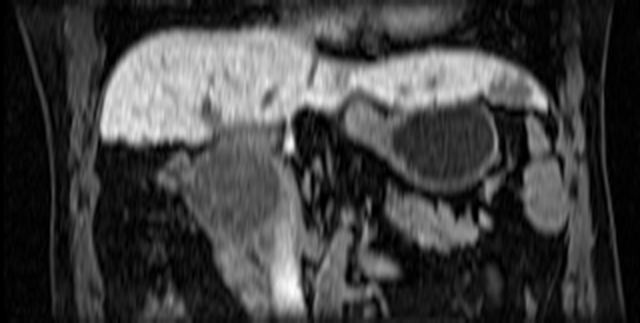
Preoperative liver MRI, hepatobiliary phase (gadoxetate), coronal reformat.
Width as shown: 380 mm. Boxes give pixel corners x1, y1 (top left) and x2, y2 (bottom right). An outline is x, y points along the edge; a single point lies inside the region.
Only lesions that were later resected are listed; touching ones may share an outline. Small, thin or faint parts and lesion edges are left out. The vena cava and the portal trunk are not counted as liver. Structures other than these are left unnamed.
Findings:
- Liver: x1=102 y1=30 x2=547 y2=261
- Spleen: x1=526 y1=121 x2=565 y2=231
- Lesion 1: x1=188 y1=131 x2=313 y2=261; measuring 89 mm on this slice; darker than the surrounding parenchyma
- Lesion 2: x1=488 y1=71 x2=533 y2=110; measuring 30 mm on this slice; hypointense relative to the liver